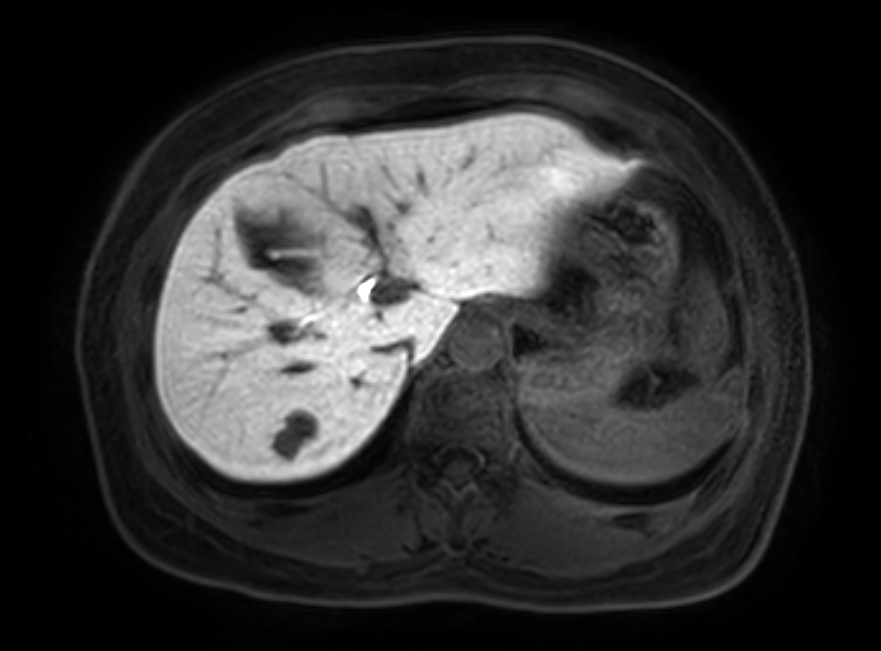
Preoperative liver MRI, hepatobiliary phase (gadoxetate), axial image.
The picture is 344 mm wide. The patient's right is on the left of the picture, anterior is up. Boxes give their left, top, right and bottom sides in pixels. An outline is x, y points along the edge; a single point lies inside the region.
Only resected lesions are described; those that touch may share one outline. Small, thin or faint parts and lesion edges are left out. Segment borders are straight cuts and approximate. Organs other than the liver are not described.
Anatomy and findings:
- Segment I (caudate lobe): (422, 318)
- Segment III (left lateral section, inferior): (463, 210)
- Segment IV (left medial section): (315, 186)
- Segment VII (right posterior section, superior): (296, 422)
- Segment VIII (right anterior section, superior): (219, 317)
- Liver lesion: left=273, top=410, right=320, bottom=462; located in segment VII; measuring 22 mm on this slice; hypointense relative to the liver